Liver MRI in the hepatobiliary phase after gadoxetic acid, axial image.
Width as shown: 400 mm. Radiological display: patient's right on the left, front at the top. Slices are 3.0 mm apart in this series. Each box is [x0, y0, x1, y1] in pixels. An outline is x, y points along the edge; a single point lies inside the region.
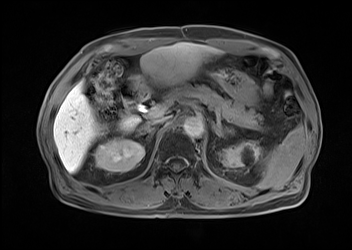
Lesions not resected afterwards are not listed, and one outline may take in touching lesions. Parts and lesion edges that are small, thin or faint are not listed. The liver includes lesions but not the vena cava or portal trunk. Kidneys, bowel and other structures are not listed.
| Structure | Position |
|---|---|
| liver | outline 81,81 82,81 81,92 91,109 92,115 95,118 98,134 94,143 88,149 78,170 73,173 69,173 58,154 58,148 53,139 53,126 55,118 68,93 and outline 178,42 192,42 206,45 225,52 209,57 194,74 174,84 162,87 150,76 142,72 140,68 140,58 142,55 157,47 170,46 |
| spleen | outline 296,128 299,128 301,133 303,134 303,148 301,149 299,158 293,165 291,171 283,179 268,179 265,175 266,161 274,151 276,151 282,145 290,132 295,130 |
| right paraspinal musculature | outline 151,177 153,178 154,190 157,186 163,186 163,179 169,179 173,184 174,193 166,192 164,201 146,207 121,205 108,198 110,194 117,191 134,192 |
| left paraspinal musculature | outline 184,179 193,180 192,185 199,190 200,180 205,179 217,189 238,191 243,198 230,205 217,207 207,206 198,203 193,199 189,192 186,192 181,188 181,181 |